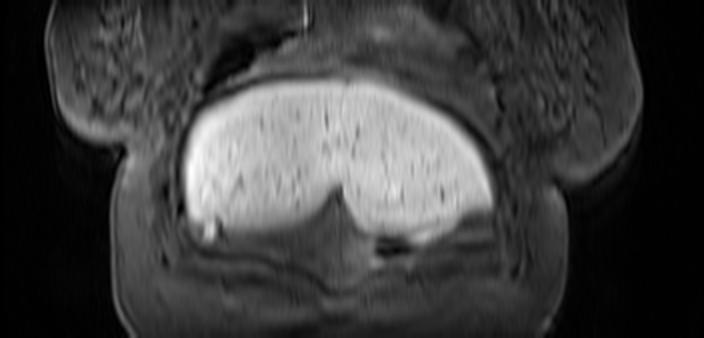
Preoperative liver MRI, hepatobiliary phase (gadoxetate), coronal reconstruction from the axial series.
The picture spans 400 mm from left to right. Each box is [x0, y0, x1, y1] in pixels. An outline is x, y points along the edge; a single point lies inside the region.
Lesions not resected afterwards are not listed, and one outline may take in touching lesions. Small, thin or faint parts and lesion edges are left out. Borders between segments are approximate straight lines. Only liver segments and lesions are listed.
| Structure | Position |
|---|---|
| S2 | outline 368,85 385,85 387,90 406,90 409,95 418,95 427,106 438,106 450,121 462,121 471,141 346,142 348,122 362,104 |
| S3 | outline 471,142 483,154 485,167 491,170 487,178 491,180 495,196 492,210 473,210 470,216 460,216 450,231 363,231 348,215 340,194 342,180 338,178 346,143 |
| S4 | outline 289,79 365,80 361,104 347,122 337,188 329,189 316,210 290,226 223,226 214,210 199,216 192,122 200,107 213,95 242,90 244,85 286,85 |
| S5 | outline 188,143 193,143 191,167 197,175 195,183 199,191 197,215 193,217 193,220 191,216 185,216 182,209 184,204 182,199 182,165 188,157 186,151 |
No lesion that was later resected is cut by this slice.